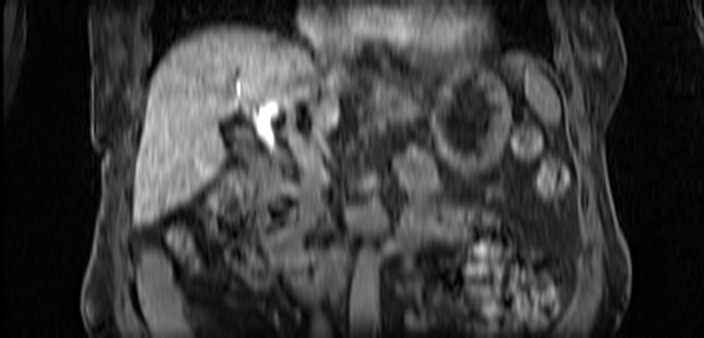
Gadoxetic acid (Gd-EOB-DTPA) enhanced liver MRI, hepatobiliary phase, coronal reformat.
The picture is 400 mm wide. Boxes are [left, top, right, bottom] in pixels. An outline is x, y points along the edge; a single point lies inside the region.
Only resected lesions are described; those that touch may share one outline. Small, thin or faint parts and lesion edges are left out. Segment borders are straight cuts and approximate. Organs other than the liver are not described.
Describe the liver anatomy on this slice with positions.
Segment 1 lies at outline 313,95 328,95 331,100 339,101 337,107 339,120 333,130 327,133 326,142 315,142 312,135 312,117 308,101. Segment 4 lies at outline 277,42 281,43 282,48 295,48 299,58 307,59 307,67 311,70 313,94 310,99 301,101 298,110 280,110 281,106 288,104 294,91 286,88 282,48 276,46. Segment 5: outline 144,116 222,116 217,135 223,149 223,162 209,175 202,189 195,189 186,200 179,200 172,210 165,210 154,221 133,226 130,212. Segment 8 is seen at outline 205,26 246,26 249,32 276,37 277,48 283,42 291,43 281,48 281,56 285,88 293,93 276,115 269,111 266,115 144,115 156,70 174,48.
No resected lesion lies on this slice.